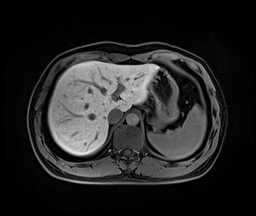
Preoperative liver MRI, hepatobiliary phase (gadoxetate), axial image.
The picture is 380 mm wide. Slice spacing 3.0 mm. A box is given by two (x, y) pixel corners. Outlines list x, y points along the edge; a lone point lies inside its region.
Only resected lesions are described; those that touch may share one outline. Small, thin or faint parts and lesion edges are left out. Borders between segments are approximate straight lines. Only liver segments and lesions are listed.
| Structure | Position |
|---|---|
| segment I | outline (119, 99) (122, 99) (130, 103) (130, 107) (125, 111) (122, 111) (118, 108) (113, 108) (111, 105) (111, 102) (113, 100) |
| segment III | (119, 64)-(157, 104) |
| segment IV | outline (91, 61) (98, 61) (118, 65) (120, 83) (117, 85) (115, 90) (111, 94) (112, 100) (111, 100) (107, 94) (102, 89) (83, 63) |
| segment VII | (48, 113)-(108, 154) |
| segment VIII | outline (82, 63) (111, 101) (110, 105) (112, 108) (109, 111) (107, 116) (70, 113) (50, 113) (49, 105) (59, 79) (68, 69) |
No resected lesion lies on this slice.